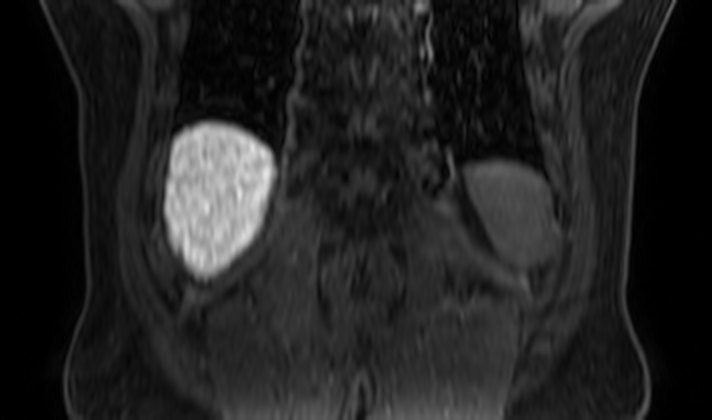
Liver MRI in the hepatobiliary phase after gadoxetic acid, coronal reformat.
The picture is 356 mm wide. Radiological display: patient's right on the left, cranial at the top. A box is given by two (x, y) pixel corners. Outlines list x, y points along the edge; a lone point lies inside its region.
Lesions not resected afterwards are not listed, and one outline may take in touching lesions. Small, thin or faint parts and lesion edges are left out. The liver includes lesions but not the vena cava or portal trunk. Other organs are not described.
The liver is seen at (166, 124)-(273, 271). The spleen is seen at (470, 164)-(547, 263).
This slice passes through no resected lesion.